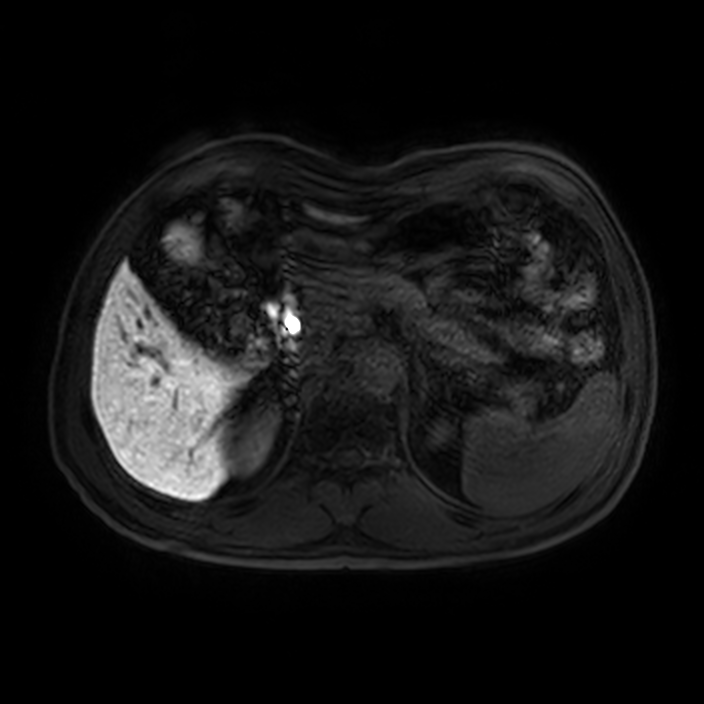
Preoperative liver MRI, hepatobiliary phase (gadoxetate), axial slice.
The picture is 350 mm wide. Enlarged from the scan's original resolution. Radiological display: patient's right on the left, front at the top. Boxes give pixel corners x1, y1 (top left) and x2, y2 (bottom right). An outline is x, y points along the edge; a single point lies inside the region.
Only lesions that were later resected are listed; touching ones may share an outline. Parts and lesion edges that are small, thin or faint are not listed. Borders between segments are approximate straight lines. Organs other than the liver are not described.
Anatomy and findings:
- Segment V (right anterior section, inferior): (136, 351)
- Segment VI (right posterior section, inferior): (174, 439)
No lesion that was later resected is cut by this slice.